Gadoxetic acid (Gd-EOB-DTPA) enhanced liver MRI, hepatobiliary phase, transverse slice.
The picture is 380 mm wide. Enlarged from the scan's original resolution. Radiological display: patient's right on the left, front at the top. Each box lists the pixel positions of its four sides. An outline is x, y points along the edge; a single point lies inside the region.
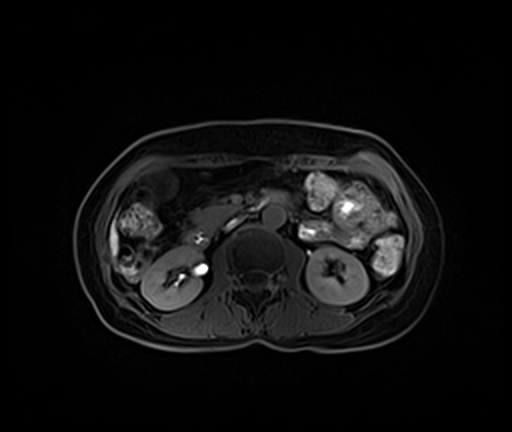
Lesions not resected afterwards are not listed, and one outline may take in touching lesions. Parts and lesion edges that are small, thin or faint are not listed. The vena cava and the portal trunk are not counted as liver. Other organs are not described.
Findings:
- Right paraspinal muscle group: left=160, top=294, right=249, bottom=337
- Left paraspinal muscle group: left=264, top=298, right=353, bottom=335
No resected lesion lies on this slice.